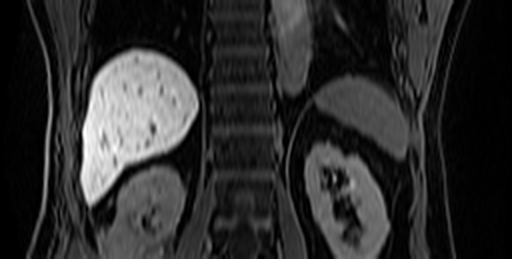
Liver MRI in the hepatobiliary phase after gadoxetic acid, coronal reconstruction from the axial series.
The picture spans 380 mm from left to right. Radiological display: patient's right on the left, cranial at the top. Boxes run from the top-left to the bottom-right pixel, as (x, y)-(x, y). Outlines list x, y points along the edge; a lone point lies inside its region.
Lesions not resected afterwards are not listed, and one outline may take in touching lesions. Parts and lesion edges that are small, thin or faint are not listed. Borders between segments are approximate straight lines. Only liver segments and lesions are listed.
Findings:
- S6: (80, 105)-(197, 205)
- S7: (90, 49)-(197, 104)